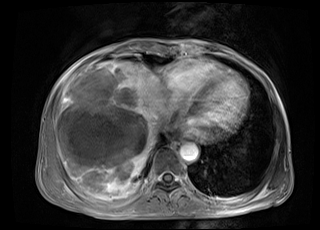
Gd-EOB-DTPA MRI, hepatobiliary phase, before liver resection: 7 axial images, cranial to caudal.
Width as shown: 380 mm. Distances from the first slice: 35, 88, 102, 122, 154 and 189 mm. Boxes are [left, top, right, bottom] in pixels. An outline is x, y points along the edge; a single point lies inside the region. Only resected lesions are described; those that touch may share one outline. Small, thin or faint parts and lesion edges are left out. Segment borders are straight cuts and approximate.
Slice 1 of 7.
Shows segments VII and VIII. Hepatic lesion at [55, 61, 169, 197], located in segments VII and VIII, measuring 167 mm on this slice.
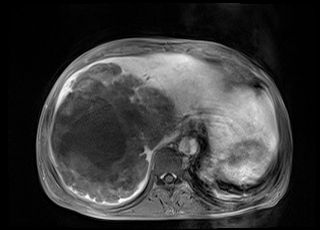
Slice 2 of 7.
Shows the liver. Hepatic lesion at [50, 62, 178, 203], measuring 170 mm on this slice, hypointense to the surrounding liver.
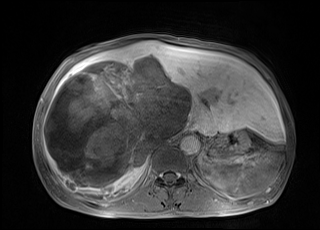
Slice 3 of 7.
Shows the liver. Hepatic lesion at [44, 54, 191, 188], measuring 185 mm on this slice, hypointense relative to the liver.
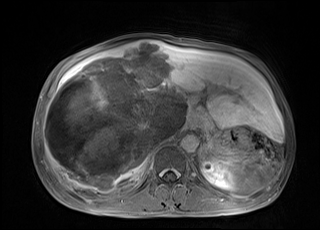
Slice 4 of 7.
Shows the liver. Hepatic lesion at [44, 41, 188, 191], measuring 192 mm on this slice, darker than the surrounding parenchyma.
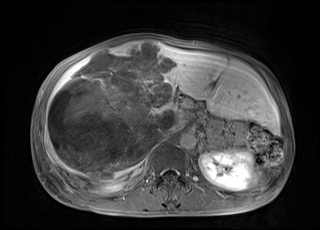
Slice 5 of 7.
Shows the liver. Hepatic lesion at [47, 41, 204, 180], measuring 190 mm on this slice, hypointense to the surrounding liver.
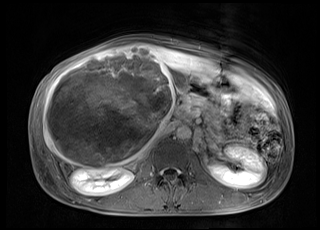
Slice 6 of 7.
Shows the liver. Hepatic lesion at [46, 47, 172, 167], 164 mm across on this slice, darker than the surrounding parenchyma.
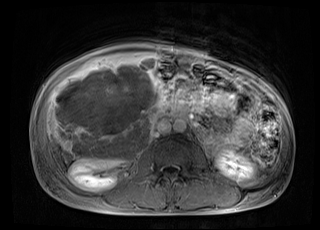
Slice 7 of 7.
Shows segments V and VI. Hepatic lesion at [55, 57, 157, 160], lying in segments V and VI, 152 mm across on this slice, hypointense to the surrounding liver.
Impression: hepatic lesion, up to 192 mm across; later resected. Pathology after resection: hepatic metastasis.